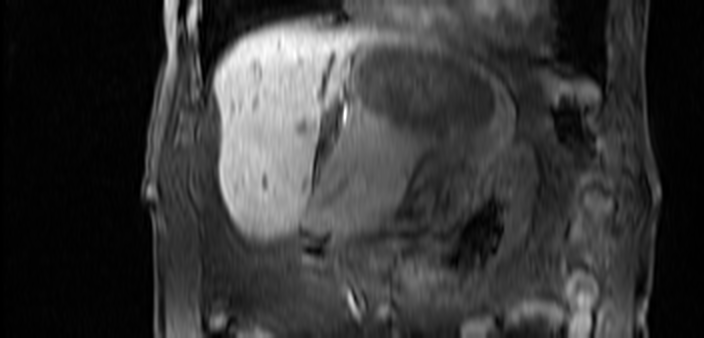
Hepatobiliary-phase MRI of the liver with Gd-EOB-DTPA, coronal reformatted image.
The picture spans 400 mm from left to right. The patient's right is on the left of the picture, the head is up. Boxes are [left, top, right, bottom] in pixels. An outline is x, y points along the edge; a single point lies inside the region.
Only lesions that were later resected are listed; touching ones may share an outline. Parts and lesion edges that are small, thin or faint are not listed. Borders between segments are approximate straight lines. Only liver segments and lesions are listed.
Segment II occupies [342, 26, 515, 115]. Segment III lies at outline 341,116 519,120 509,128 506,142 495,143 503,151 495,152 490,163 465,152 461,142 435,147 407,180 397,215 373,226 370,237 315,237 306,217 328,154 344,130 336,125. Segment IV: outline 277,21 324,21 326,26 353,27 347,104 321,112 313,194 297,230 272,242 247,242 238,222 256,194 260,59 266,27. Segment V: outline 224,127 257,127 257,162 253,170 255,194 243,207 238,221 235,216 228,215 222,194 220,170. Segment VIII: [214, 26, 265, 126]. The liver lesion is seen at [350, 42, 501, 147], located in segment II with extension into segment III, longest diameter 86 mm here, hypointense relative to the liver.